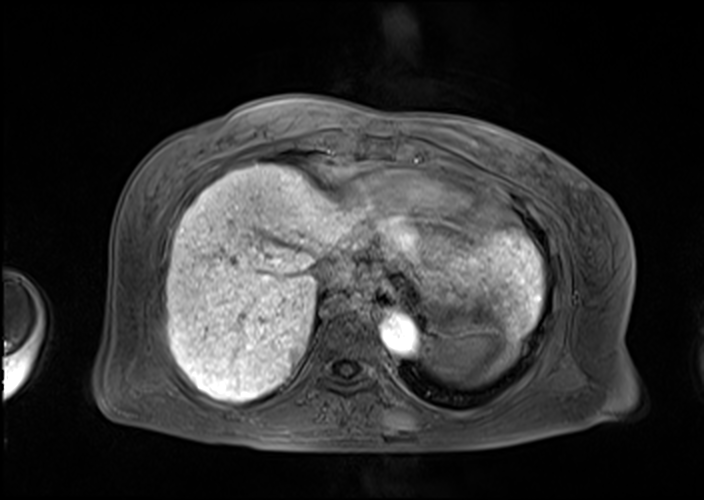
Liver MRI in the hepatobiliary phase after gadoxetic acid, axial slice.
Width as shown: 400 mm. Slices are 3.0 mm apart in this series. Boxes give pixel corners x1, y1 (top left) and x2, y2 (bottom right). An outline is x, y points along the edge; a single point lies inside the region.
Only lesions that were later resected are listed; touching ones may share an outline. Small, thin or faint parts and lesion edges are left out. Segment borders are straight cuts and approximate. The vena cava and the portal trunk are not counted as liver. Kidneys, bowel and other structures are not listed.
{"liver": "outline 252,166 273,166 297,174 310,192 335,206 347,222 349,237 343,249 316,257 307,268 315,288 313,319 289,373 279,383 251,397 216,397 196,385 174,359 168,339 168,266 178,228 194,202 222,178 and outline 506,226 519,228 533,242 543,270 541,309 535,327 521,337 512,335 506,306 497,295 460,287 456,283 460,260 494,230", "spleen": "outline 486,336 495,338 495,351 491,357 459,371 442,371 436,367 434,356 440,346 448,342"}